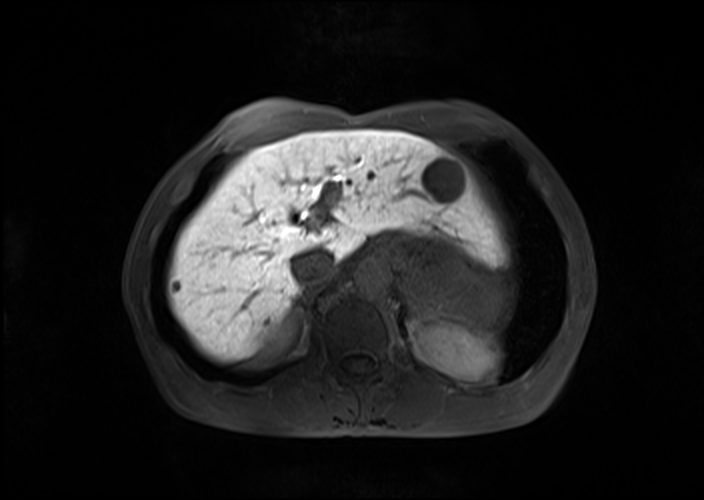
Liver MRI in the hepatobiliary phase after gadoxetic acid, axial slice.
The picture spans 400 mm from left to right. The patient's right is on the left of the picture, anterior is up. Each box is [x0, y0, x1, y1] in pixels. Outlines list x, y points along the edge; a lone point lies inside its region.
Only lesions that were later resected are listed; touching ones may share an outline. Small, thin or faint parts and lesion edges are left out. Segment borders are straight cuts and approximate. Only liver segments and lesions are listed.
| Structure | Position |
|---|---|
| segment 1 | outline 332,220 341,220 367,232 363,243 339,261 323,245 312,245 314,230 321,230 |
| segment 2 | outline 350,128 403,130 461,158 475,174 503,226 507,265 490,267 449,239 431,233 401,227 368,233 338,219 332,208 342,187 338,175 340,130 |
| segment 4 | outline 330,128 339,130 337,175 324,175 311,190 309,203 298,213 252,150 276,138 |
| segment 7 | outline 178,248 291,254 289,271 299,291 283,323 261,349 243,359 222,361 198,347 170,303 170,272 174,250 |
| segment 8 | outline 246,152 253,152 309,226 313,232 311,247 295,255 178,247 176,238 184,224 226,170 |
| liver lesion | outline 438,156 453,158 465,168 465,193 455,203 434,201 420,185 422,168; in segment 2; longest diameter 29 mm here; darker than the surrounding parenchyma |